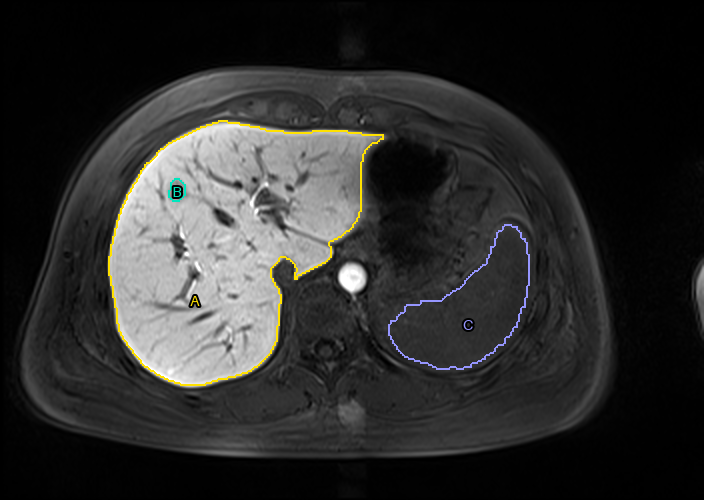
Preoperative liver MRI, hepatobiliary phase (gadoxetate), transverse slice, with regions outlined and lettered.
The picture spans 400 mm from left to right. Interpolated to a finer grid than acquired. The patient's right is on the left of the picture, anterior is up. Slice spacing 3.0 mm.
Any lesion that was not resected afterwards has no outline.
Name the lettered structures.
A: liver
B: focal liver lesion (later resected)
C: spleen